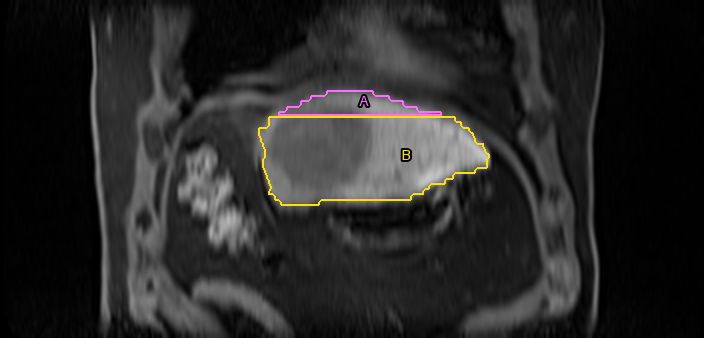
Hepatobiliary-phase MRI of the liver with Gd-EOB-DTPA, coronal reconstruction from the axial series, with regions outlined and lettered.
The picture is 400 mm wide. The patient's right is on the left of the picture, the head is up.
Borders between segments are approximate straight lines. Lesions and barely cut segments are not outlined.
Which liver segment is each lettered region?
A: Couinaud segment II
B: Couinaud segment III